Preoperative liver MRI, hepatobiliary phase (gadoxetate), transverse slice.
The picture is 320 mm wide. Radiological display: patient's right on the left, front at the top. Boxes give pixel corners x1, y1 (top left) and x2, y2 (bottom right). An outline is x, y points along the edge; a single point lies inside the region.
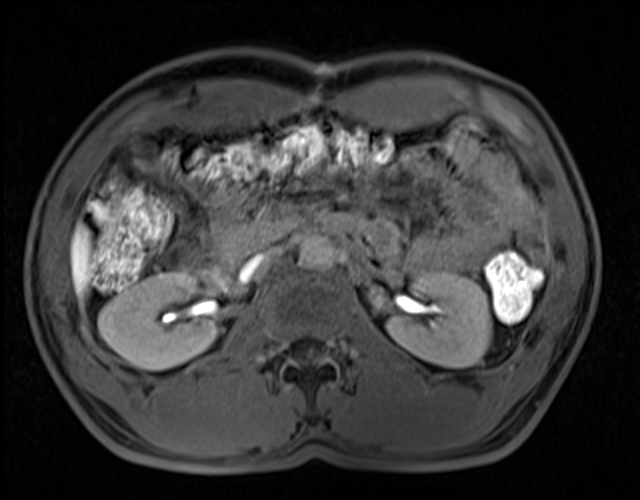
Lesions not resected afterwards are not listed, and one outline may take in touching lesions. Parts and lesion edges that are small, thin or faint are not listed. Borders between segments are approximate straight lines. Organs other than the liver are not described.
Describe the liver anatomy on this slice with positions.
Segment VI (right posterior section, inferior) occupies outline 74,240 87,246 85,281 83,285 79,287 76,285 76,280 74,279 74,266 72,265 72,242.
No lesion that was later resected is cut by this slice.